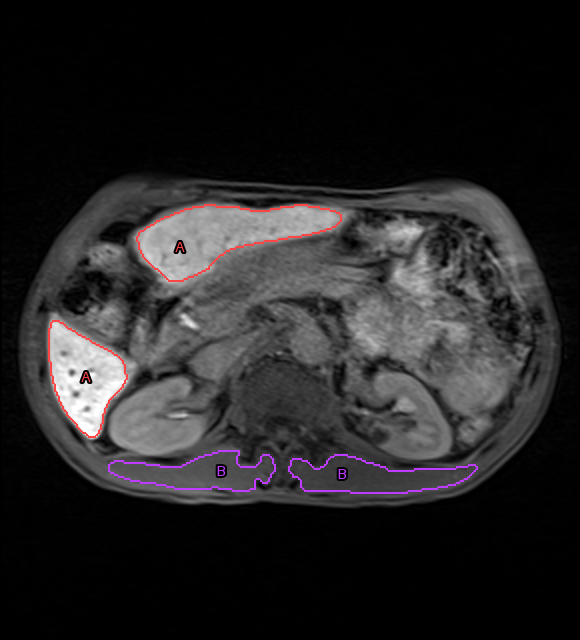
Preoperative liver MRI, hepatobiliary phase (gadoxetate), axial image, with regions outlined and lettered.
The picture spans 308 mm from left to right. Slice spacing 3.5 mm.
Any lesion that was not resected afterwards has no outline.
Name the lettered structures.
A: liver
B: paraspinal musculature